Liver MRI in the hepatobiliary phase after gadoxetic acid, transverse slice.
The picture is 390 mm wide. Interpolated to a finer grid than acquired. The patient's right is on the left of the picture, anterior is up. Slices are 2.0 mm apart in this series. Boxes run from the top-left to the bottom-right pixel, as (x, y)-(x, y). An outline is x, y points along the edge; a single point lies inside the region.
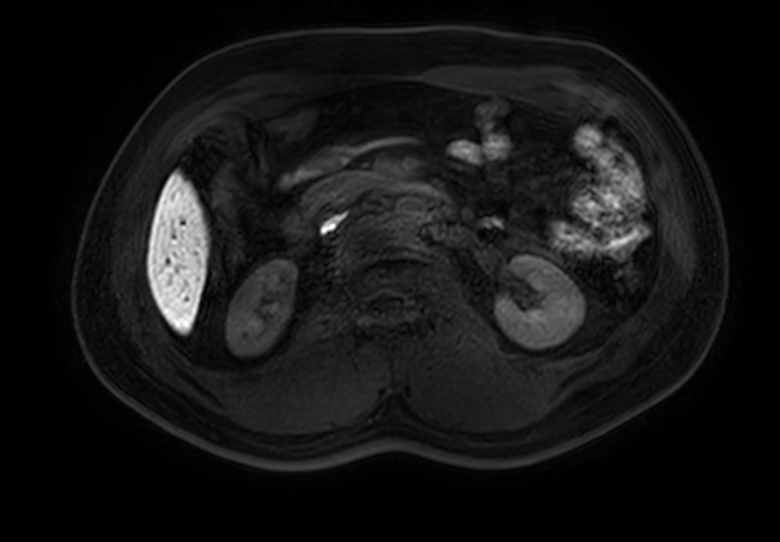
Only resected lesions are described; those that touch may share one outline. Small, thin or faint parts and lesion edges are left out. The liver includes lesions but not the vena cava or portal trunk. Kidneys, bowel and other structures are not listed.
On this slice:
- Liver: (148, 172)-(207, 335)
- Right paraspinal muscle group (erector spinae): (230, 340)-(389, 431)
- Left paraspinal muscle group (erector spinae): (402, 326)-(559, 429)
No lesion that was later resected is cut by this slice.